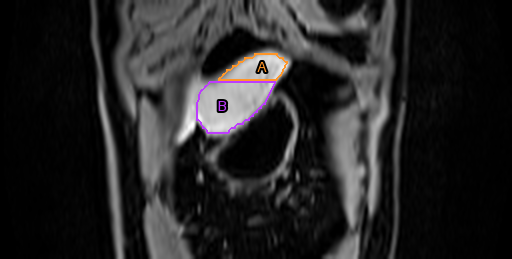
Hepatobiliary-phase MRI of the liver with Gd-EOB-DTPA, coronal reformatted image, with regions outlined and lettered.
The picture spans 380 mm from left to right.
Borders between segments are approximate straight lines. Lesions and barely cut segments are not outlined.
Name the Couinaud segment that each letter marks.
A: Couinaud segment II
B: Couinaud segment III